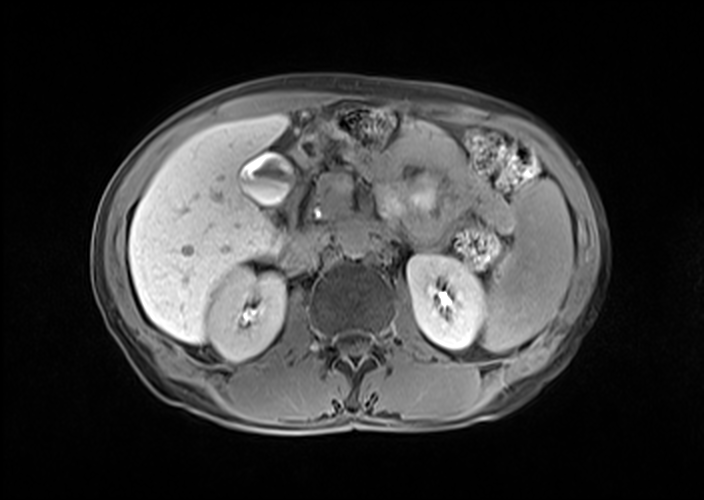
Hepatobiliary-phase MRI of the liver with Gd-EOB-DTPA, axial slice.
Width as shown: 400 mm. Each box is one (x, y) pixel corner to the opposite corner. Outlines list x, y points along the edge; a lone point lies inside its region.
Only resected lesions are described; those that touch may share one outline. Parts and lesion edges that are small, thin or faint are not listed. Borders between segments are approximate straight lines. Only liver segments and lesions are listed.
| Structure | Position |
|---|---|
| segment IV | outline 268,116 287,116 287,127 277,139 260,147 255,153 250,153 226,125 230,122 251,120 252,118 267,118 |
| segment V | outline 224,126 251,154 231,176 233,191 271,220 281,230 283,241 134,279 130,271 130,230 144,192 184,144 212,128 |
| segment VI | outline 274,242 283,242 277,253 238,263 215,284 205,308 205,339 201,343 188,343 170,335 148,317 136,291 136,278 |
This slice passes through no resected lesion.